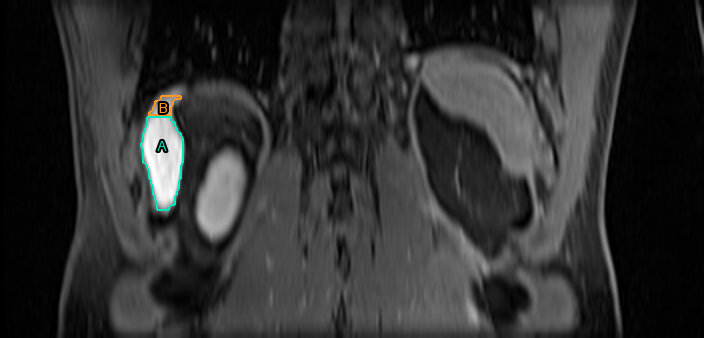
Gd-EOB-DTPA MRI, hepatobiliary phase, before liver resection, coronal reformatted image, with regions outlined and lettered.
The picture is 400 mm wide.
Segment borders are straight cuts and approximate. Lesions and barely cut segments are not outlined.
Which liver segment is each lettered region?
A: segment 6
B: segment 7